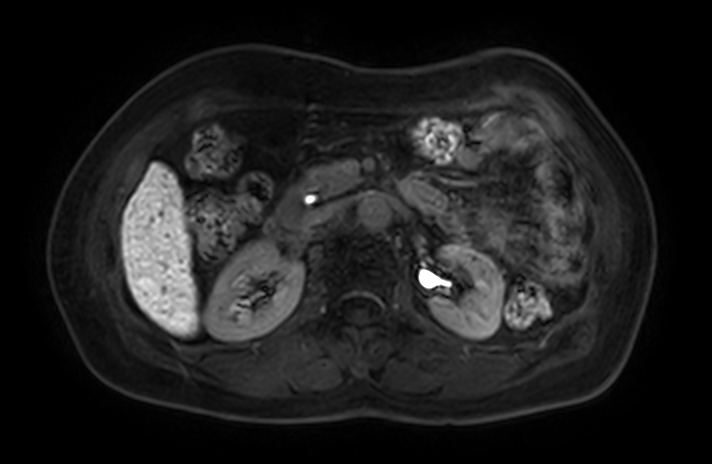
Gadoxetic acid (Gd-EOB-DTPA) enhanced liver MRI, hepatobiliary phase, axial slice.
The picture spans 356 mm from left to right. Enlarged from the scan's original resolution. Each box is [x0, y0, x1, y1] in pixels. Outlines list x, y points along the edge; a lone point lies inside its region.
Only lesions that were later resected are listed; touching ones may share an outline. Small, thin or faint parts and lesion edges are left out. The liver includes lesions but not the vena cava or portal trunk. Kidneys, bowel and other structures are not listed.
The liver occupies outline 152,164 163,166 175,178 181,194 187,269 195,294 195,327 189,333 176,333 158,323 138,303 128,281 122,237 124,212. Right back muscle group (paraspinal): outline 300,336 355,346 357,359 343,370 345,379 341,385 294,391 291,395 268,395 236,385 216,375 210,367 214,358 261,358. The left back muscle group (paraspinal) is seen at outline 388,336 403,336 404,342 416,338 447,340 468,350 515,354 521,363 497,383 465,393 446,393 441,387 431,391 398,391 384,381 388,368 376,359 376,344.